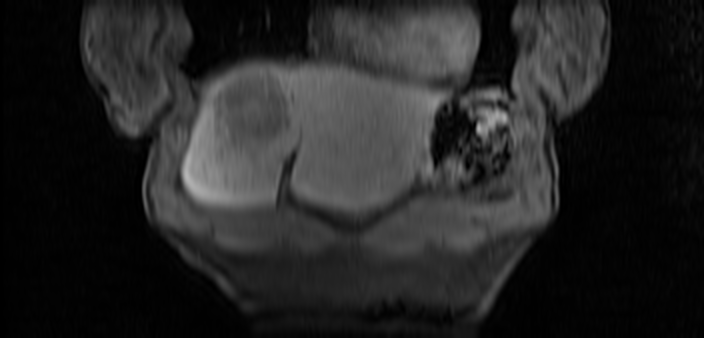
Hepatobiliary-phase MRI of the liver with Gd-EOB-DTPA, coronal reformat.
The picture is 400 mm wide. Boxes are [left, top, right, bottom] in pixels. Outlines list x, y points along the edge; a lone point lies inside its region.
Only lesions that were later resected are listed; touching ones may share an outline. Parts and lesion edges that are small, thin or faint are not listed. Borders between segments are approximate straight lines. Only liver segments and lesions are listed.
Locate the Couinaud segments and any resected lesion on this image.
Segment II: [316, 74, 439, 126]. Segment III is seen at [292, 126, 429, 210]. Segment IV is seen at outline 245,63 290,63 293,74 325,74 323,109 299,133 301,146 283,159 272,205 209,205 194,188 188,143 212,85 221,74 242,74. Segment V: outline 185,163 195,165 195,172 191,175 191,178 193,180 193,188 201,191 198,200 193,200 190,194 186,194 184,188 184,175 182,172 182,165. The hepatic lesion is seen at [218, 69, 289, 147], in segment IV, longest diameter 50 mm here, darker than the surrounding parenchyma.